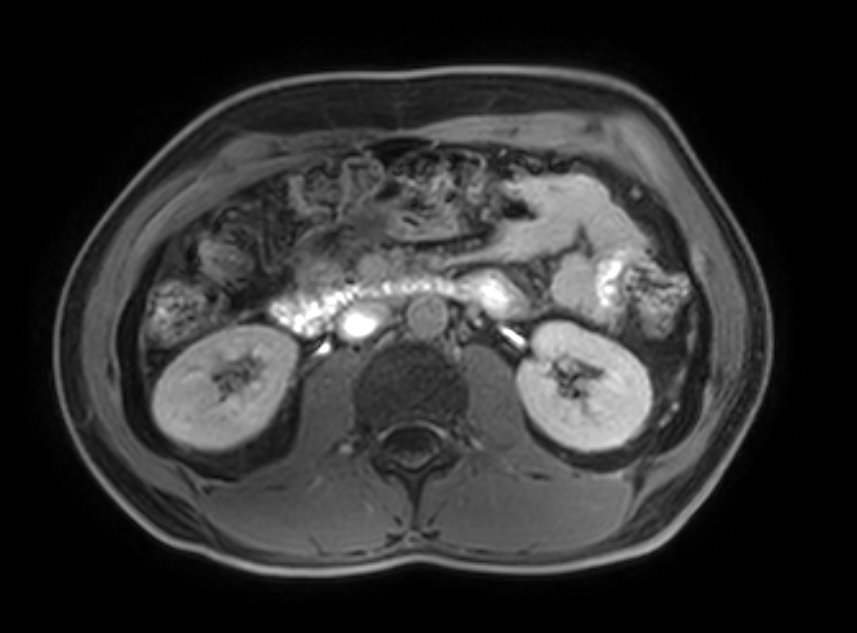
Hepatobiliary-phase MRI of the liver with Gd-EOB-DTPA, axial slice.
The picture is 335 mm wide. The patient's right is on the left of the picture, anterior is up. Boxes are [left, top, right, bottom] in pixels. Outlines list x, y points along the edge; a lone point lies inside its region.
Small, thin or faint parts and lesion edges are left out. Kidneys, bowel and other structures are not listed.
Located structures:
- Right paraspinal musculature: [209, 471, 405, 551]
- Left paraspinal musculature: [421, 471, 629, 550]